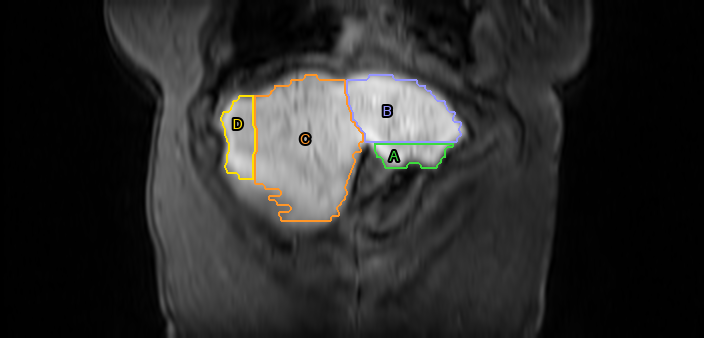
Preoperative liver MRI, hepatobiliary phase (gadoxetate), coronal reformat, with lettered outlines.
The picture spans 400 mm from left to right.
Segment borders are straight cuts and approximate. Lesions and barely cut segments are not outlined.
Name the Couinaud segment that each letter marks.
A: segment 3
B: segment 2
C: segment 4
D: segment 8